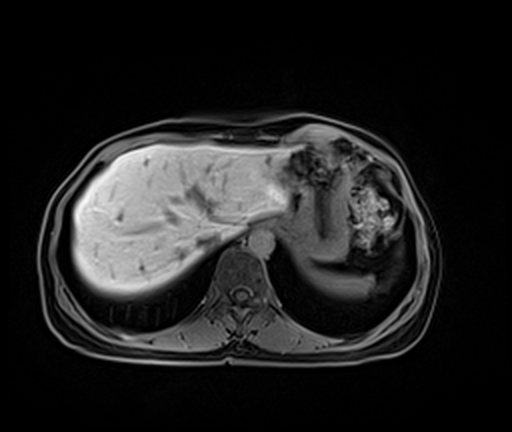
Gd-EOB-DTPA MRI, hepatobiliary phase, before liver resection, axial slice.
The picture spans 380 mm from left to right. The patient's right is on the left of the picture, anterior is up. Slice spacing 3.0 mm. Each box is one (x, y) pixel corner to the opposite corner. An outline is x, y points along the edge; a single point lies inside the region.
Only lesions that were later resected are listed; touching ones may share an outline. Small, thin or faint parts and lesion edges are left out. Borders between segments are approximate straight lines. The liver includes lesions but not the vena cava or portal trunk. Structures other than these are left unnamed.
The liver occupies (74, 144) to (287, 293). The spleen is seen at (310, 270) to (375, 295).
No resected lesion lies on this slice.